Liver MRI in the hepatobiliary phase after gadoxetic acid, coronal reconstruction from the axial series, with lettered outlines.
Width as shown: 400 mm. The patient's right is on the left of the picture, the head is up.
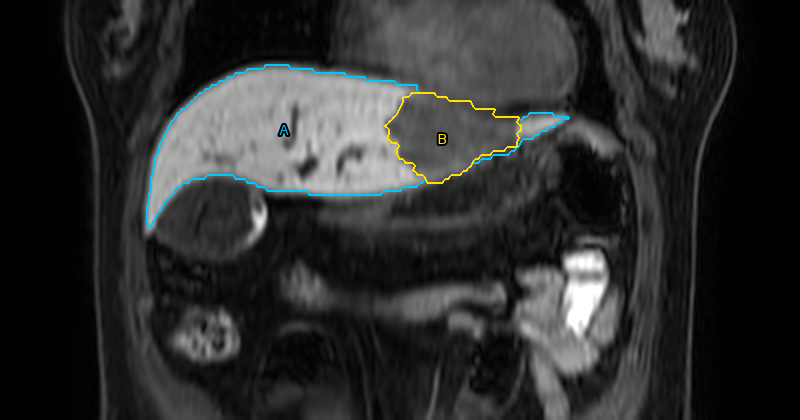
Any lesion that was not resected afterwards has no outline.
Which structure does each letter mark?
A: liver
B: focal liver lesion (later resected)